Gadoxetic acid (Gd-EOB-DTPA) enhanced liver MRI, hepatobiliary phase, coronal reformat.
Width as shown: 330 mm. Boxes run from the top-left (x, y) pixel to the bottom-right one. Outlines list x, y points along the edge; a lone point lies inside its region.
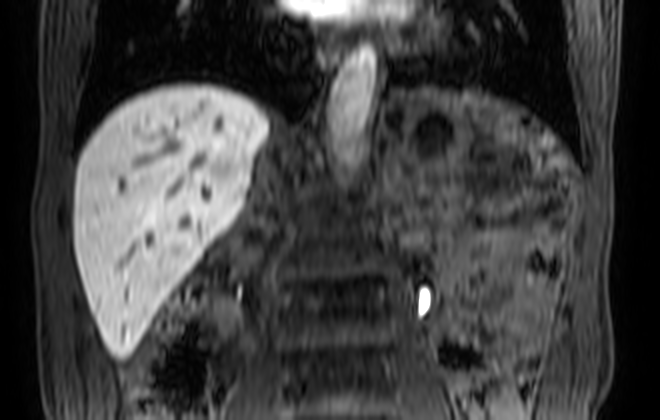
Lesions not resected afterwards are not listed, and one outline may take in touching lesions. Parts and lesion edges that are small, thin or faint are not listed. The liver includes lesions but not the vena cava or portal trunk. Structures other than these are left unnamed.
{"liver": "outline 165,84 212,84 244,96 261,113 265,134 251,157 239,210 173,285 133,350 124,359 117,359 104,342 76,258 74,201 78,165 86,145 113,112 135,96"}
No resected lesion lies on this slice.